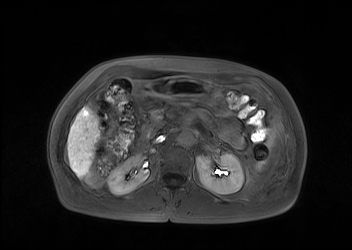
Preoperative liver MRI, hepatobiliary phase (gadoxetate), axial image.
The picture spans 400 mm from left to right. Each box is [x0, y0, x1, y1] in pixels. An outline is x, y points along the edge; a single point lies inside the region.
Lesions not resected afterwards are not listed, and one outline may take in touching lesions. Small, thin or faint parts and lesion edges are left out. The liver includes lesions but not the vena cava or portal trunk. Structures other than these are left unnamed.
{"liver": "outline 83,107 90,107 93,110 94,115 99,122 100,132 98,140 95,143 90,168 81,176 78,175 71,166 68,141 73,122", "right paraspinal muscle group": "(147, 198)", "left paraspinal muscle group": "(197, 202)"}